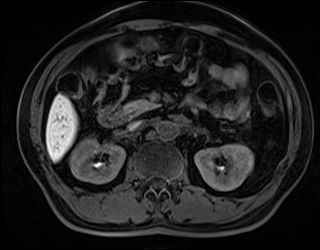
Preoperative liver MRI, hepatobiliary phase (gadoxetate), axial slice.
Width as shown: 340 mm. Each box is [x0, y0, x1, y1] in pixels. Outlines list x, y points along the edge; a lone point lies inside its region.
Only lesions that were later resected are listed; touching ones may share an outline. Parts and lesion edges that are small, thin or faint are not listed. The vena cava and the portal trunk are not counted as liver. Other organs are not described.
The liver is seen at outline 59,92 61,92 72,104 77,118 78,128 76,131 78,133 67,152 56,162 54,162 47,151 46,128 51,105. Right paraspinal muscle group (erector spinae): outline 128,189 133,189 137,194 138,202 148,198 155,203 151,211 146,211 146,220 133,222 130,217 126,222 98,220 83,213 76,203 82,197 108,196. The left paraspinal muscle group (erector spinae) occupies outline 184,189 192,193 199,192 208,199 215,197 230,201 236,206 236,211 229,217 208,222 192,221 189,217 176,221 171,216 172,210 163,211 161,204 170,198 177,203 179,194.